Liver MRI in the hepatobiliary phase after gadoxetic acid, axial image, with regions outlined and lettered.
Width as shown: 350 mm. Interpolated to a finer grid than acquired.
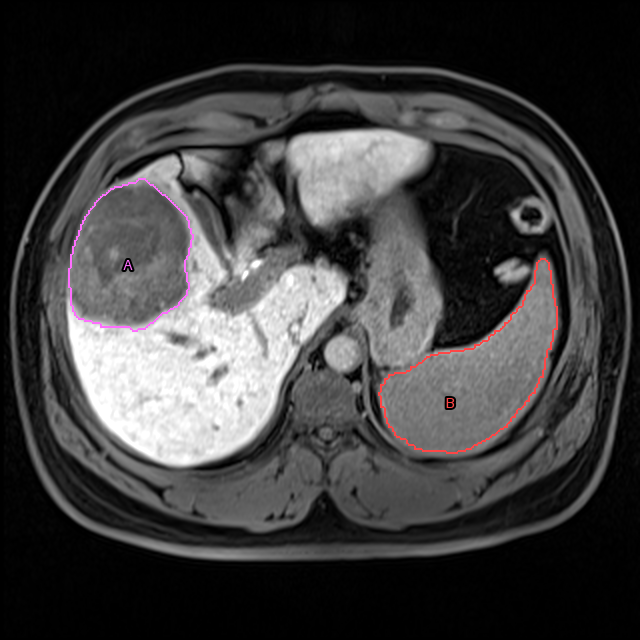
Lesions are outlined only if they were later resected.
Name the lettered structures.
A: hepatic lesion (later resected)
B: spleen